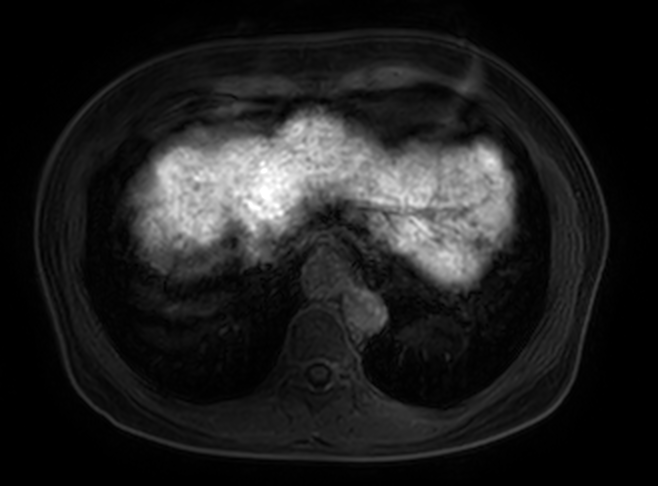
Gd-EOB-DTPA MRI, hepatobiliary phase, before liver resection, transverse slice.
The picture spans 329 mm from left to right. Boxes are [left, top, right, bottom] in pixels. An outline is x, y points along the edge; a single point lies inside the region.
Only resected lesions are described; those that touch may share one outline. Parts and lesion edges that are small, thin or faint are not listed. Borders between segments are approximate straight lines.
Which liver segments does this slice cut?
S2, S4 and S8.
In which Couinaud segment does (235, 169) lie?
S4.
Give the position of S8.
Outline 146,160 153,160 269,247 253,251 234,247 227,255 173,265 158,265 144,259 128,233 128,184.
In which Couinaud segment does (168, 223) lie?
S8.